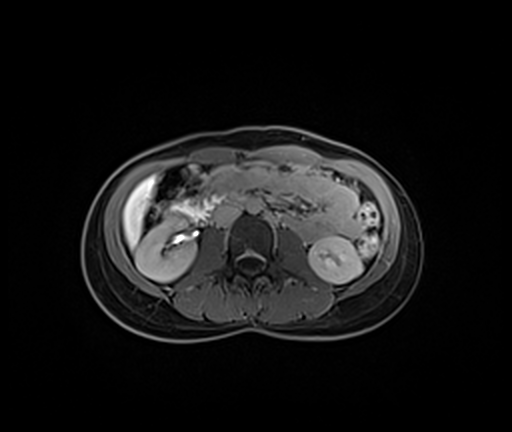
Liver MRI in the hepatobiliary phase after gadoxetic acid, axial image.
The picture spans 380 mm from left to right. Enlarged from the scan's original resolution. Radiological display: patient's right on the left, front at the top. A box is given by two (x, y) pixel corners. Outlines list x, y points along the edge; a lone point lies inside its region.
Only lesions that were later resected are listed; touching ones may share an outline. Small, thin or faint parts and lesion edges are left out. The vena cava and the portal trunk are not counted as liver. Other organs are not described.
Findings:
- Liver: outline (148, 178) (153, 178) (151, 193) (147, 198) (147, 205) (145, 206) (143, 215) (141, 216) (141, 231) (139, 232) (139, 239) (133, 247) (130, 247) (128, 238) (126, 237) (126, 226) (124, 225) (124, 222) (126, 221) (124, 219) (124, 210) (126, 209) (126, 204) (128, 203) (132, 192)
- Right paraspinal muscle group (erector spinae): (174, 282)-(247, 321)
- Left paraspinal muscle group (erector spinae): (260, 284)-(333, 323)
No resected lesion lies on this slice.